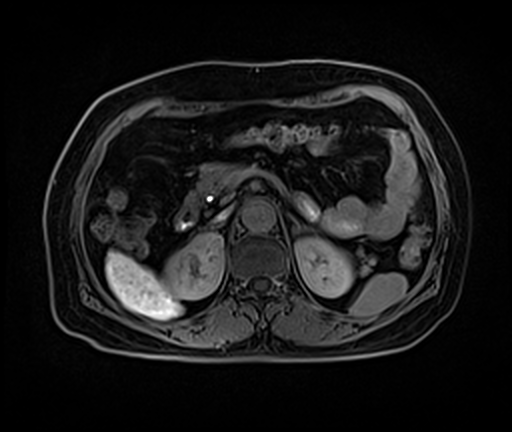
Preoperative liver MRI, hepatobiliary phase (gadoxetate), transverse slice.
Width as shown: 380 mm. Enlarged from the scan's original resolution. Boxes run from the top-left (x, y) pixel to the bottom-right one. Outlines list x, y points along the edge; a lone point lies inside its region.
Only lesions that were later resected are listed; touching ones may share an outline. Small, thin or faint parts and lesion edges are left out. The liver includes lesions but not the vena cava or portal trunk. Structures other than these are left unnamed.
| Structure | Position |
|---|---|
| liver | outline 110,252 123,254 140,268 147,270 159,282 163,291 181,308 179,313 158,319 124,305 114,293 106,273 106,262 |
| spleen | outline 384,274 403,276 407,282 405,295 399,300 399,303 390,303 385,309 377,313 356,315 352,311 354,300 370,283 372,278 |
| right back muscle group (paraspinal) | outline 228,300 235,306 236,316 244,306 253,308 257,314 255,321 249,313 243,314 253,326 253,331 245,339 226,341 223,345 196,345 172,335 174,330 203,326 204,318 213,314 |
| left back muscle group (paraspinal) | outline 294,296 322,320 338,326 353,326 357,331 350,331 335,341 304,341 276,333 272,326 280,312 274,311 266,317 266,310 270,306 283,306 283,311 291,314 |